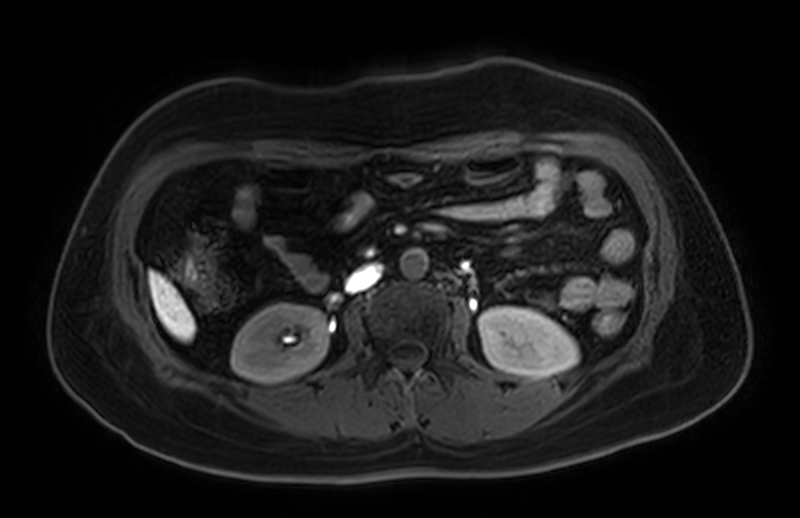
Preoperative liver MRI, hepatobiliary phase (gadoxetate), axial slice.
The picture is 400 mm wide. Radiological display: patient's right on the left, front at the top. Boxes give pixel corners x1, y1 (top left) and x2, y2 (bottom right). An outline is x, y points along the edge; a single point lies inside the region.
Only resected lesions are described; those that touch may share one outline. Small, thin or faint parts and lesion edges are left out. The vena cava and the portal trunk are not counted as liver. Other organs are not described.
The liver lies at x1=150 y1=274 x2=193 y2=339. Right back muscle group (paraspinal): x1=244 y1=378 x2=399 y2=437. The left back muscle group (paraspinal) is seen at x1=408 y1=374 x2=559 y2=441.
No resected lesion lies on this slice.